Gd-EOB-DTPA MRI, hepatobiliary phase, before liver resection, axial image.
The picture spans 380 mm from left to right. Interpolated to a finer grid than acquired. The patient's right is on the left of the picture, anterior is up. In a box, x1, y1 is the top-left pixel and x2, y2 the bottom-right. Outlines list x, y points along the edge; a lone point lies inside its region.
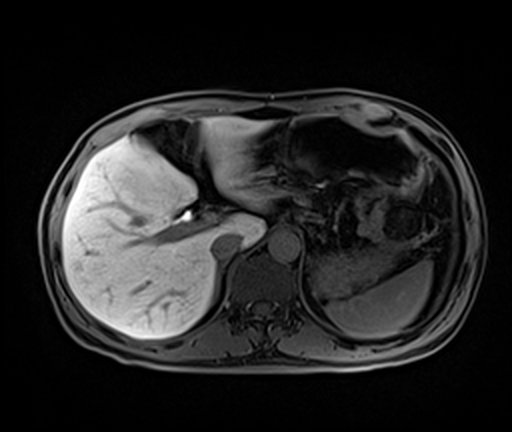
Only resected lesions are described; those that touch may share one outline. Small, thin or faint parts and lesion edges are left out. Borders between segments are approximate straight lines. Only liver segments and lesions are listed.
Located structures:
- Segment I (caudate lobe): outline 234,214 251,214 261,218 265,224 263,235 251,245 244,245 242,238 235,233 224,233 216,237 214,228 227,222
- Segment III (left lateral section, inferior): outline 214,116 239,116 248,120 271,122 265,129 254,133 243,148 247,163 243,170 241,187 251,196 253,203 226,193 216,183 214,164 202,133 202,122
- Segment IV (left medial section): outline 122,138 135,138 147,144 178,172 187,176 195,186 195,197 187,205 174,209 153,197 118,183 88,165 100,150
- Segment V (right anterior section, inferior): outline 86,166 134,192 153,198 175,210 171,216 171,223 153,236 158,244 173,244 213,230 215,239 211,242 209,251 68,283 62,247 64,218
- Segment VI (right posterior section, inferior): outline 206,252 211,254 215,264 213,287 207,307 187,329 175,335 128,335 92,315 70,287 72,282
- Liver lesion: outline 76,260 81,260 83,262 83,271 80,271 79,273 72,271 72,268 70,267 70,264; lying in segment V; longest diameter 11 mm here